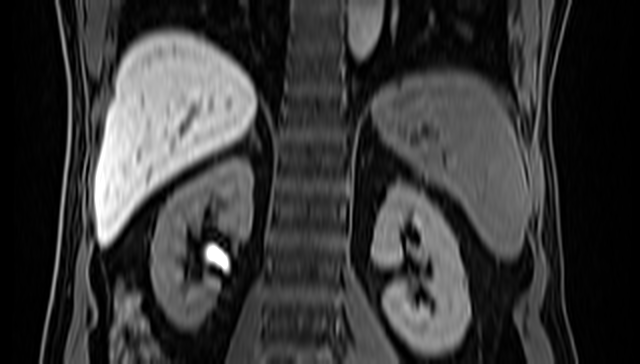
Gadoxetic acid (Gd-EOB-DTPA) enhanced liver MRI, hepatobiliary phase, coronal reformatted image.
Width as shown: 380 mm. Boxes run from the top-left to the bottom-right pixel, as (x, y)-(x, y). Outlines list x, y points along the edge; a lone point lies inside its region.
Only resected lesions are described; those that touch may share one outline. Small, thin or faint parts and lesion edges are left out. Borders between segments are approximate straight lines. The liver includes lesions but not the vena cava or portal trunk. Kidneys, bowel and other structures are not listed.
The liver lies at (92, 35)-(255, 247). Spleen: outline (433, 71) (474, 76) (509, 112) (527, 193) (519, 246) (512, 257) (497, 257) (478, 236) (464, 203) (426, 171) (417, 171) (397, 146) (382, 140) (374, 107) (426, 106) (424, 92) (410, 87) (415, 76).
No lesion that was later resected is cut by this slice.